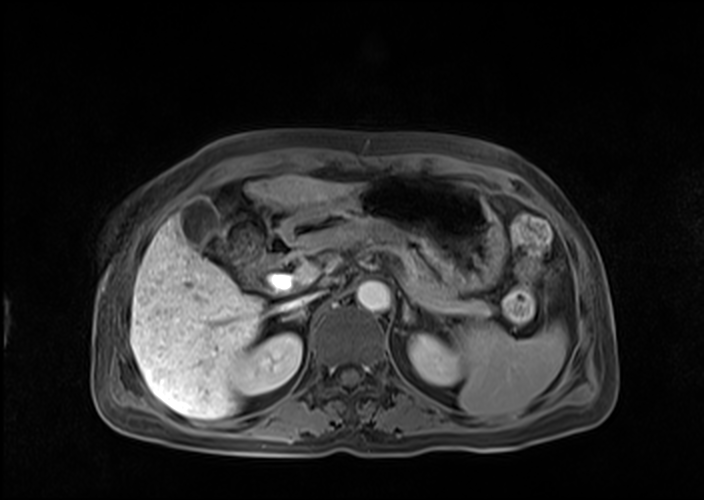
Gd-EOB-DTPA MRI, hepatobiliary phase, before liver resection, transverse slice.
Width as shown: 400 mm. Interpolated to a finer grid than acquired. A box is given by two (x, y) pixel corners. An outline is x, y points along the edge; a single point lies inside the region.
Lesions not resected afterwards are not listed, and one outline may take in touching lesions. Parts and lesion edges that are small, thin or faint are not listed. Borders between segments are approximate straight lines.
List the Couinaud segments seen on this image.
Segments III, V and VI.
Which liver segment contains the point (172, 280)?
Segment V.
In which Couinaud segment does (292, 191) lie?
Segment III.
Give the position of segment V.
Outline (168, 218) (175, 218) (187, 245) (217, 266) (240, 294) (259, 298) (263, 302) (261, 311) (130, 319) (132, 290) (142, 254) (160, 224).
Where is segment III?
(244, 174)-(359, 207).